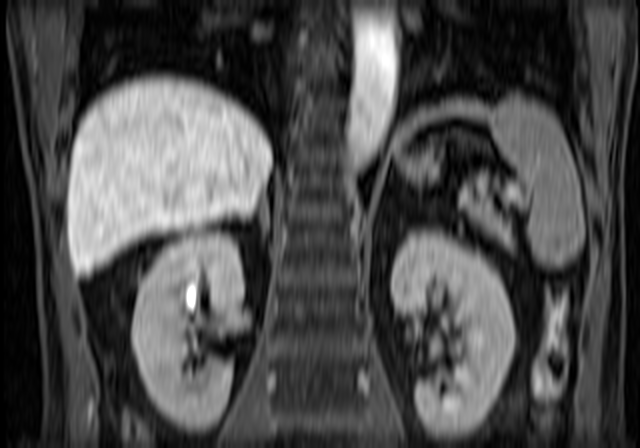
Hepatobiliary-phase MRI of the liver with Gd-EOB-DTPA, coronal reformat.
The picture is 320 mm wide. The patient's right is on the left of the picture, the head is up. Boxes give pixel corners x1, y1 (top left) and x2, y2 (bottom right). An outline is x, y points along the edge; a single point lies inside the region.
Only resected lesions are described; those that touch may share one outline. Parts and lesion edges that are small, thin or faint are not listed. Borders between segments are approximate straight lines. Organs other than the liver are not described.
Couinaud segment VI: outline 70,188 257,189 257,201 248,216 219,216 216,223 207,223 204,230 185,230 182,237 141,237 132,251 119,251 100,272 73,272 66,236 66,197. Couinaud segment VII: outline 129,77 182,77 185,84 202,84 205,91 236,105 259,127 271,148 263,187 71,188 70,155 78,120 101,91 114,91.
This slice passes through no resected lesion.